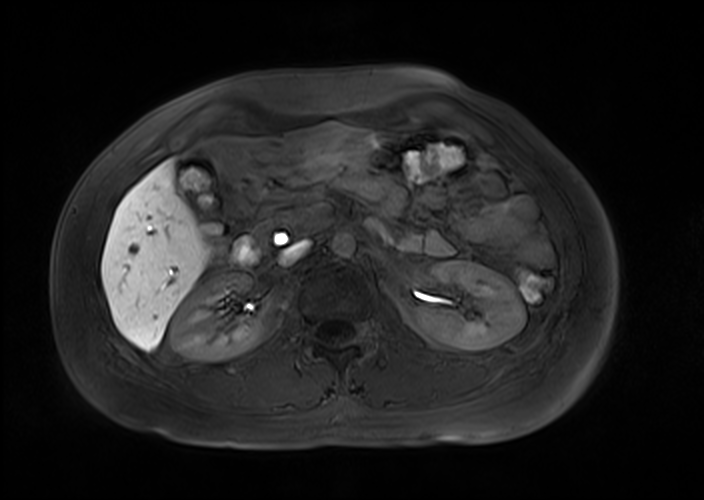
Liver MRI in the hepatobiliary phase after gadoxetic acid, axial image.
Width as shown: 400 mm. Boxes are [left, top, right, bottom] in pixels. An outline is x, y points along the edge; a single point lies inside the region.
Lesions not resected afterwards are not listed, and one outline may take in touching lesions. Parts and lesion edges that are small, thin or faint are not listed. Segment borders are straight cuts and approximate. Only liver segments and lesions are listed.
Segment V (right anterior section, inferior) lies at outline 168,158 173,158 173,191 193,218 205,250 205,263 181,299 112,315 102,281 102,254 114,214 122,200. Segment VI (right posterior section, inferior) lies at outline 174,300 179,303 171,312 159,341 151,349 144,349 128,339 114,321 116,314.
No resected lesion lies on this slice.